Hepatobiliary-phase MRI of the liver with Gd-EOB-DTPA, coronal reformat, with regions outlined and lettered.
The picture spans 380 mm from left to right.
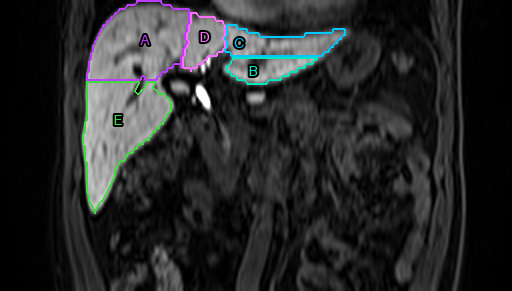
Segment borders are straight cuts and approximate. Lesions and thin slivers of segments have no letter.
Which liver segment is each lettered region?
A: segment VIII
B: segment III
C: segment II
D: segment IV
E: segment V